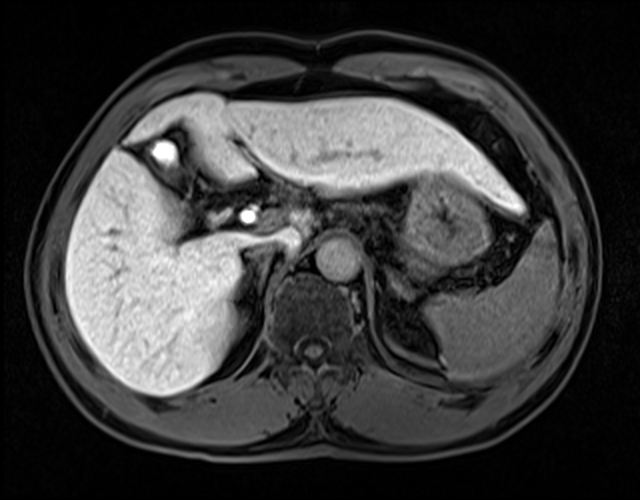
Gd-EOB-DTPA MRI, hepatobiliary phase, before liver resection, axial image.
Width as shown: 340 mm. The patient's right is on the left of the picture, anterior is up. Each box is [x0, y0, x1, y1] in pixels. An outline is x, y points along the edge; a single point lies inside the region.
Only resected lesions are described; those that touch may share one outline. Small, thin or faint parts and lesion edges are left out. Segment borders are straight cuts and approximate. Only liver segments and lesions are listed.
{"Couinaud segment I": "(291, 236)", "Couinaud segment III": "[228, 98, 521, 209]", "Couinaud segment IV": "outline 190,94 215,94 227,102 227,115 237,134 233,143 243,159 255,168 253,175 241,179 216,175 200,159 194,136 181,119 168,123 149,137 130,139 138,122 154,108", "Couinaud segment V": "outline 112,150 129,154 177,204 183,235 190,240 220,232 245,236 249,241 239,248 237,257 66,267 72,224 94,176", "Couinaud segment VI": "[66, 258, 239, 395]"}
No lesion that was later resected is cut by this slice.